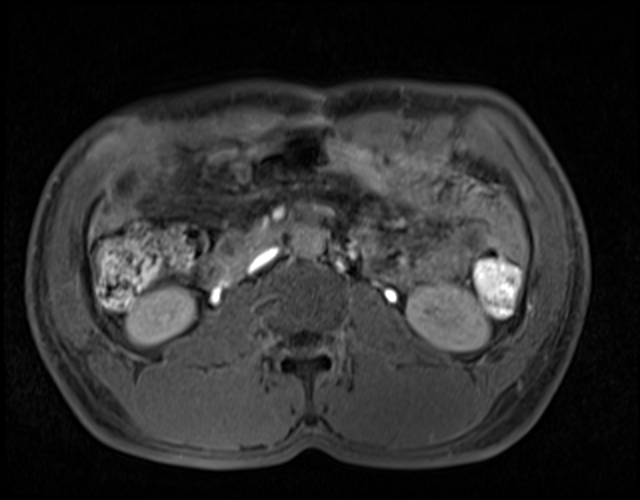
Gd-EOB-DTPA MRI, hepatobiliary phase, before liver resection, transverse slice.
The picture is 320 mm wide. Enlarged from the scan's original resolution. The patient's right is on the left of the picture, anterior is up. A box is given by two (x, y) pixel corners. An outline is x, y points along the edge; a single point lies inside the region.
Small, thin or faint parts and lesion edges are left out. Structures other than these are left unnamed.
Right paraspinal musculature: outline (154, 366) (189, 368) (204, 376) (229, 366) (234, 372) (251, 372) (256, 384) (274, 378) (293, 380) (299, 386) (299, 415) (275, 441) (260, 441) (259, 445) (249, 447) (198, 447) (164, 439) (150, 431) (134, 403) (136, 378). The left paraspinal musculature is seen at outline (364, 362) (457, 370) (479, 392) (477, 415) (463, 429) (421, 443) (400, 445) (352, 437) (336, 427) (326, 410) (316, 403) (316, 384) (322, 378) (337, 378) (340, 384) (353, 388) (354, 370).